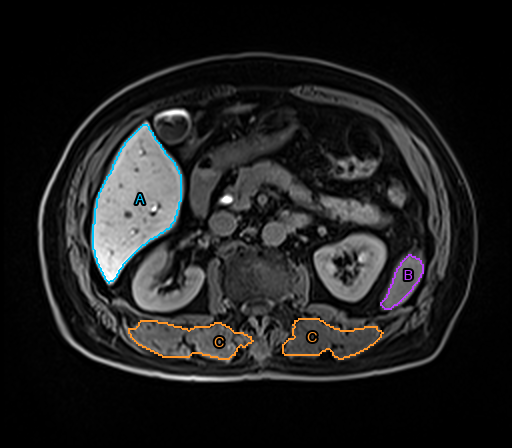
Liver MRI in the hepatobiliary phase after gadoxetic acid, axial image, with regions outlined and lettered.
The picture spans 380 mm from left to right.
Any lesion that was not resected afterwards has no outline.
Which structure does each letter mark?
A: liver
B: spleen
C: paraspinal muscle group